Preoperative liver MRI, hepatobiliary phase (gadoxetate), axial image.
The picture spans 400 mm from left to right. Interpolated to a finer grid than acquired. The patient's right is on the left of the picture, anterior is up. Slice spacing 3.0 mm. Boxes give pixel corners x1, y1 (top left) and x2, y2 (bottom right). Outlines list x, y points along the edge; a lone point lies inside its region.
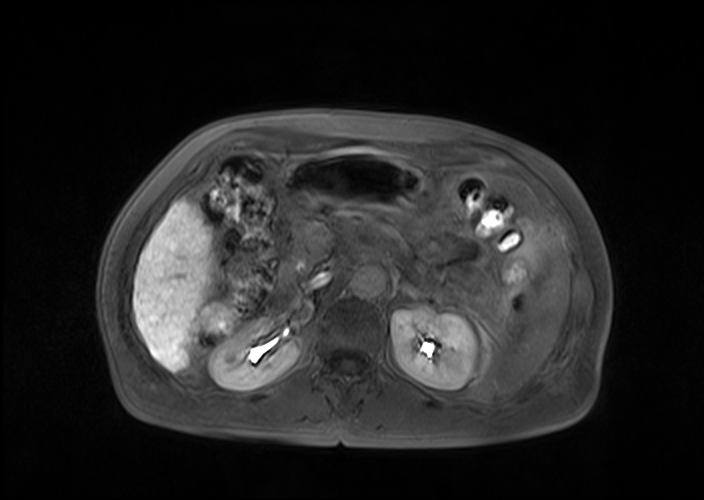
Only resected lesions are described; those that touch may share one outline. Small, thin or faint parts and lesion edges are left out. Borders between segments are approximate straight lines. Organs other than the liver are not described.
Segment 5 lies at x1=134 y1=200 x2=211 y2=301. Segment 6 is seen at x1=136 y1=296 x2=203 y2=369.